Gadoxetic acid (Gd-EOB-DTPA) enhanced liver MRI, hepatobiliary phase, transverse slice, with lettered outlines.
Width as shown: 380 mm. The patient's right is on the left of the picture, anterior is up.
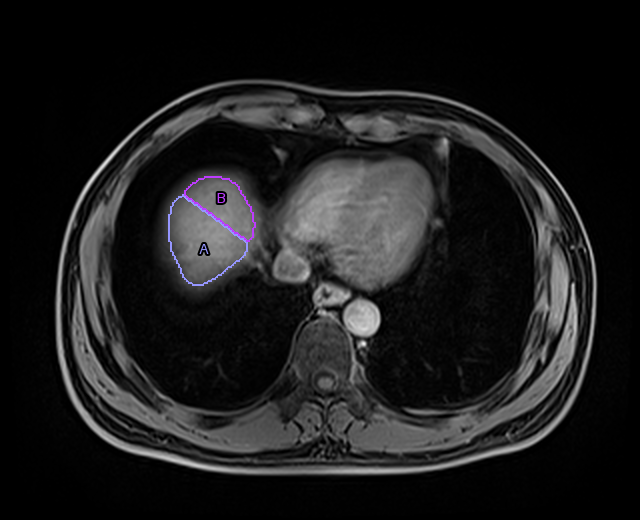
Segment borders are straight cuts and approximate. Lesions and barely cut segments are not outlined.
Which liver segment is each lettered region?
A: segment VIII (right anterior section, superior)
B: segment IV (left medial section)